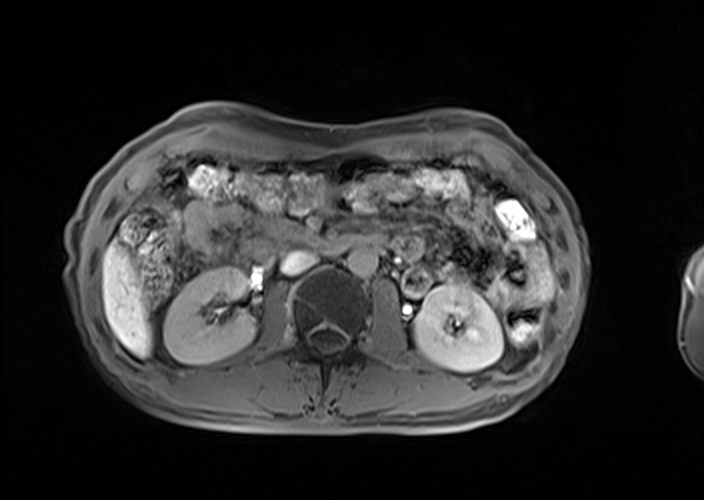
Hepatobiliary-phase MRI of the liver with Gd-EOB-DTPA, axial slice.
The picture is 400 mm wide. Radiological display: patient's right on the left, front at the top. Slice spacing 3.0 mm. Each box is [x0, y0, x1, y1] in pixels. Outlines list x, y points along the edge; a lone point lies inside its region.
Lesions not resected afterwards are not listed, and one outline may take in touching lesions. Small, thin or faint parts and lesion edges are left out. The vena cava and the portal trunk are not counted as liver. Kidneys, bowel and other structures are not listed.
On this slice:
- Liver: [102, 242, 151, 357]
- Right paraspinal musculature: [178, 358, 317, 415]
- Left paraspinal musculature: [330, 362, 465, 415]